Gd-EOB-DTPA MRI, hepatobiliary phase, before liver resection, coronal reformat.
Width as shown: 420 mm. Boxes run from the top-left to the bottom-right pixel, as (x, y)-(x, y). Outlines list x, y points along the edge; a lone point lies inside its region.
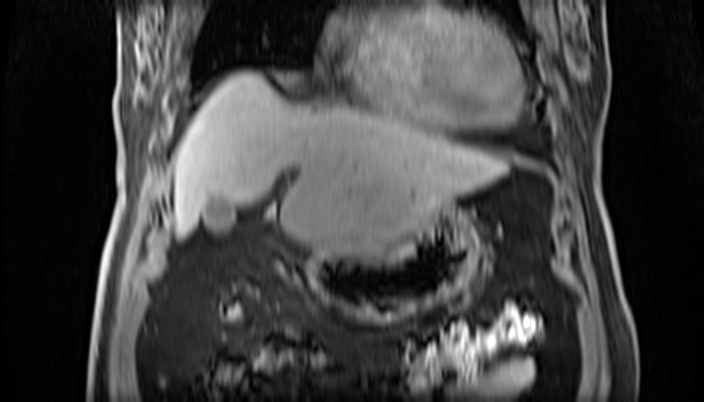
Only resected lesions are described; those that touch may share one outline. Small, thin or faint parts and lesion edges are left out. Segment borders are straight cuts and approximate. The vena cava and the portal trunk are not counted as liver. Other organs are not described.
{"liver": "outline (233, 70) (262, 75) (281, 101) (311, 111) (381, 111) (425, 121) (419, 126) (425, 136) (500, 156) (509, 169) (378, 250) (323, 250) (314, 240) (289, 240) (280, 207) (300, 179) (298, 170) (285, 170) (262, 200) (207, 200) (181, 240) (174, 229) (176, 152) (202, 101)"}
No lesion that was later resected is cut by this slice.